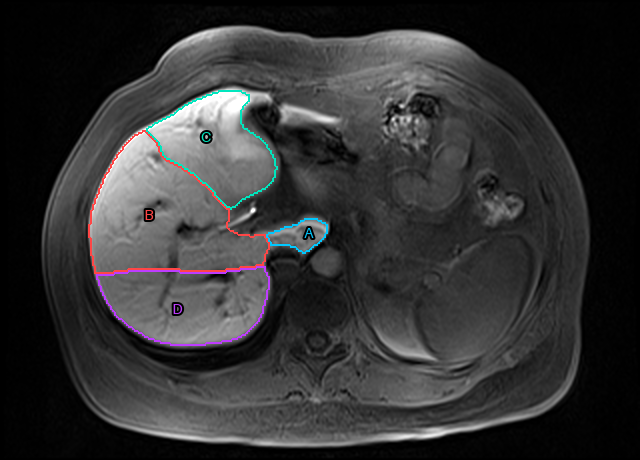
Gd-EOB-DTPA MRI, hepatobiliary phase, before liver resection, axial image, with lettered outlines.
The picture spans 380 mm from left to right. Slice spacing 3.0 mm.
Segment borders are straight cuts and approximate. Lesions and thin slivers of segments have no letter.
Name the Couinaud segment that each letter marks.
A: segment I
B: segment VIII
C: segment IV
D: segment VII